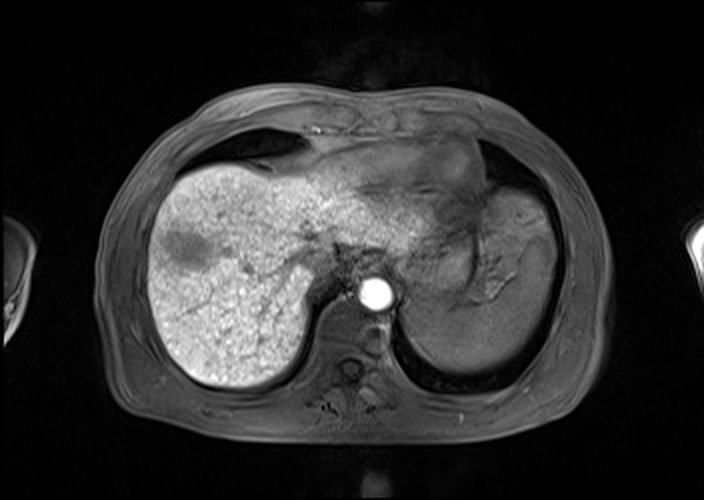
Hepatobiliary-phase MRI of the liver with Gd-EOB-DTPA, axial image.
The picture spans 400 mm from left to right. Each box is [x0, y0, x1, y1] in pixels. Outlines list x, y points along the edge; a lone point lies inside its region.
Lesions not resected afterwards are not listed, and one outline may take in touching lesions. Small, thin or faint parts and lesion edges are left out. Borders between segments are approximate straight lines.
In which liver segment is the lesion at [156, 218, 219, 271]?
Segment VIII.
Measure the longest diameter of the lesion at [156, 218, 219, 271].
About 38 mm.
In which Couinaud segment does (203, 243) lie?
Segment VIII (right anterior section, superior).
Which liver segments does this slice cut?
Segments II, IV, VII and VIII.